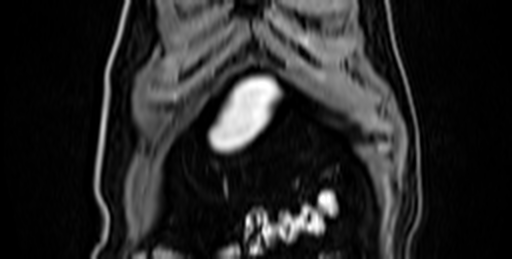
Gadoxetic acid (Gd-EOB-DTPA) enhanced liver MRI, hepatobiliary phase, coronal reconstruction from the axial series.
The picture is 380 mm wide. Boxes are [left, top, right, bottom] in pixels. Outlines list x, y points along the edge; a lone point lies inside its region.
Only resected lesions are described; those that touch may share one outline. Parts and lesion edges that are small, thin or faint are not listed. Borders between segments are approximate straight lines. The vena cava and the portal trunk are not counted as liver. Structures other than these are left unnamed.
The liver lies at outline 247,77 268,77 277,86 273,95 279,99 273,100 267,106 269,124 261,130 258,137 246,141 245,148 240,149 238,153 215,153 210,144 210,134 206,130 218,124 220,114 224,112 222,106 232,104 230,100 224,99 227,93 234,91 232,86 242,85.
This slice passes through no resected lesion.